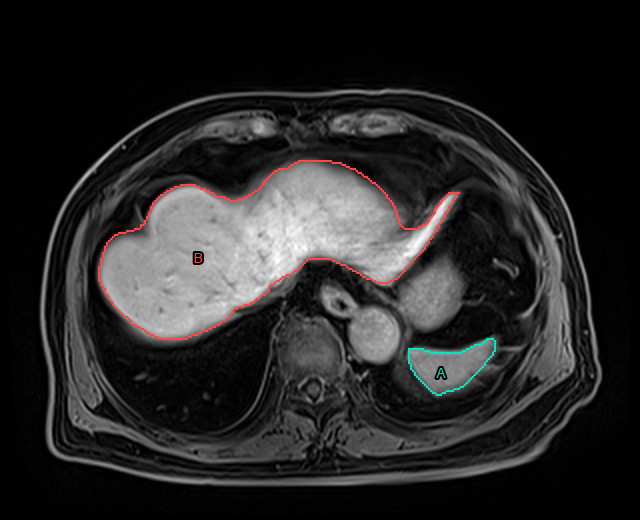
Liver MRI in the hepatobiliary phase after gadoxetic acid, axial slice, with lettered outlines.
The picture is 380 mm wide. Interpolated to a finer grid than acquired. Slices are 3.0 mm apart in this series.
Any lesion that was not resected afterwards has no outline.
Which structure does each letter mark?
A: spleen
B: liver